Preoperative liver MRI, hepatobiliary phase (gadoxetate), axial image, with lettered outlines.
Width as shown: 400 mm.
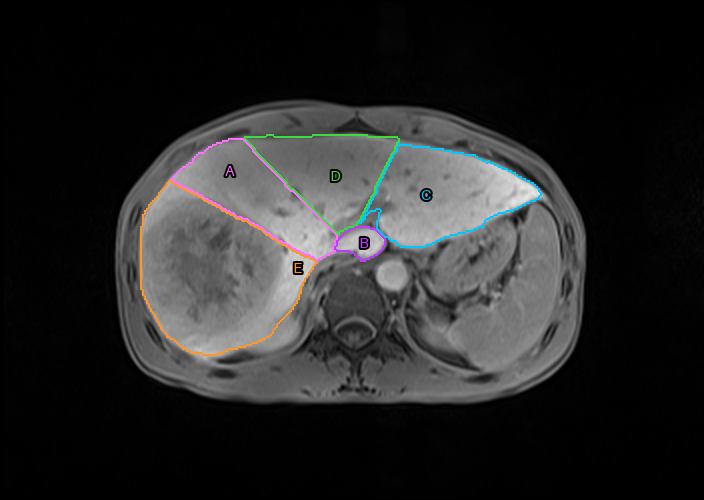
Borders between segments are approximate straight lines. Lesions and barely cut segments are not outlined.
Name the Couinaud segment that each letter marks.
A: S8
B: S1
C: S2
D: S4
E: S7